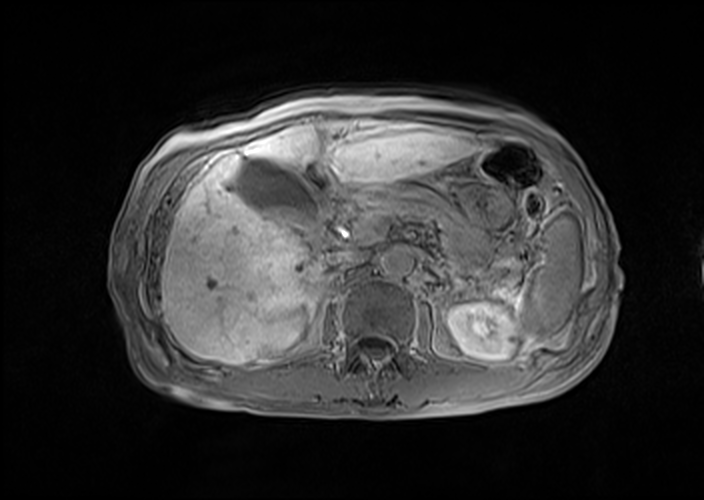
Hepatobiliary-phase MRI of the liver with Gd-EOB-DTPA, transverse slice.
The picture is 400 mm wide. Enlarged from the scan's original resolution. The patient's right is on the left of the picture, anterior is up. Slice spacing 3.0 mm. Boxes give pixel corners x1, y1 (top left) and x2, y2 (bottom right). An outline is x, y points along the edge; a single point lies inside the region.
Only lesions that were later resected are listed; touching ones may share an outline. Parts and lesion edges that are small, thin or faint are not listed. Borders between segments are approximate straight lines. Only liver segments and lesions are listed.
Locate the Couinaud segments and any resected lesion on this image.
Segment III: (372, 161). Segment IV: (294, 145). Segment V is seen at (217, 241). Segment VI: (228, 325).